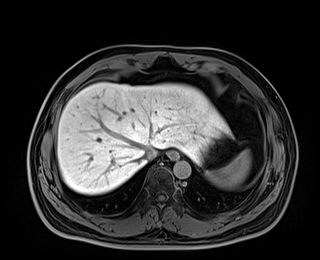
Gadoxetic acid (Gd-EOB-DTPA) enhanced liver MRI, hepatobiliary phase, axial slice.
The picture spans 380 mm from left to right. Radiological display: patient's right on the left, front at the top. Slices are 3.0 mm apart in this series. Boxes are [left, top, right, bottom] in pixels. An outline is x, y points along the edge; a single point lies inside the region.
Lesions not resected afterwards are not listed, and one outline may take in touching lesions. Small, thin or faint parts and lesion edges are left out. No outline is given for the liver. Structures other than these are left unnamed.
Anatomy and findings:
- Spleen: outline 245,151 247,151 249,155 248,167 246,174 238,182 233,185 221,185 211,179 209,175 210,172 222,171 228,168